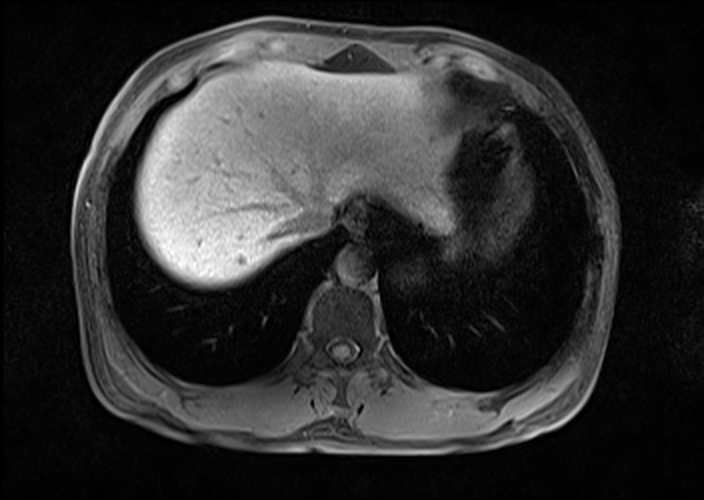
Hepatobiliary-phase MRI of the liver with Gd-EOB-DTPA, axial image.
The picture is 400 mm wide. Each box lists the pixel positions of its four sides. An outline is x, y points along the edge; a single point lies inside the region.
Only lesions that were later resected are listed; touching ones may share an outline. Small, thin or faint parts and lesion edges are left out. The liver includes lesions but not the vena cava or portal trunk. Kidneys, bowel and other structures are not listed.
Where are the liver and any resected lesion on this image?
The liver occupies outline (260, 62) (289, 62) (326, 74) (419, 76) (441, 98) (439, 125) (455, 136) (443, 170) (451, 229) (426, 225) (375, 189) (354, 189) (335, 203) (320, 199) (304, 205) (279, 226) (291, 241) (237, 279) (198, 283) (170, 271) (148, 243) (138, 207) (138, 178) (152, 136) (166, 114) (208, 80).
This slice passes through no resected lesion.